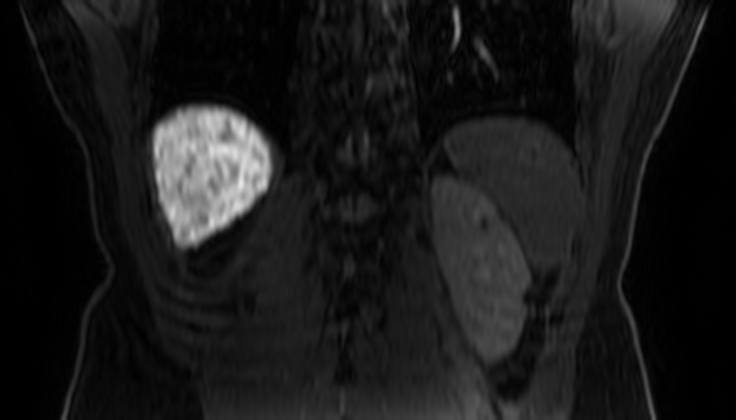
Liver MRI in the hepatobiliary phase after gadoxetic acid, coronal reformatted image.
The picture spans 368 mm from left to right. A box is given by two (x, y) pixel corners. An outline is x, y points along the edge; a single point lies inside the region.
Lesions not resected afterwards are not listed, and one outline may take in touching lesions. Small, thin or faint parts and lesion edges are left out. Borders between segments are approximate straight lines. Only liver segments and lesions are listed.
S6 is seen at outline (156, 184) (265, 186) (254, 207) (249, 207) (202, 243) (187, 247) (182, 255) (177, 255) (176, 249) (182, 245) (175, 243) (174, 237) (168, 234) (174, 229) (166, 226) (168, 221) (156, 206). S7: outline (203, 104) (228, 108) (261, 129) (259, 134) (267, 137) (265, 142) (271, 145) (269, 158) (275, 165) (268, 183) (154, 182) (152, 137) (154, 129) (164, 122) (160, 117).
No lesion that was later resected is cut by this slice.